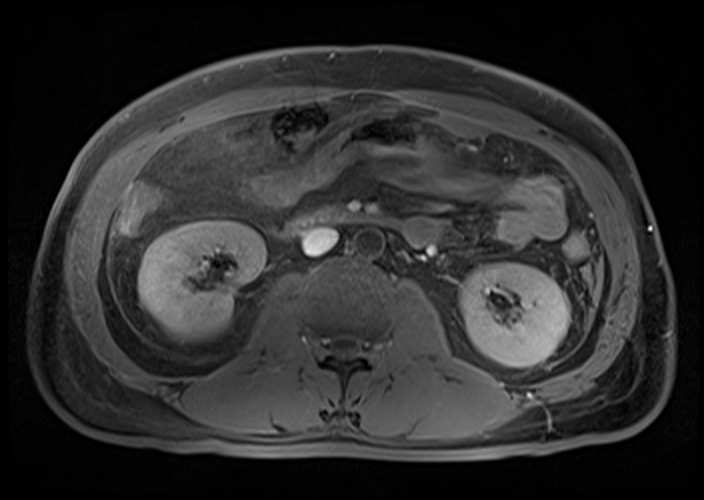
Liver MRI in the hepatobiliary phase after gadoxetic acid, transverse slice.
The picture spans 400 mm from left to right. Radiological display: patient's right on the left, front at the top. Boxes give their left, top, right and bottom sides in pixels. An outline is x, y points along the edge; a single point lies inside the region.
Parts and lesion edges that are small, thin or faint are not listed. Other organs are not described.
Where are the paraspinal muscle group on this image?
Right paraspinal muscle group: outline (296, 360) (323, 368) (339, 386) (337, 403) (331, 411) (321, 414) (321, 429) (290, 431) (276, 427) (265, 433) (238, 431) (202, 419) (186, 403) (186, 394) (196, 386) (247, 378) (280, 362) (293, 364). The left paraspinal muscle group is seen at outline (388, 362) (417, 364) (456, 384) (499, 388) (509, 394) (509, 403) (501, 421) (483, 431) (470, 431) (445, 439) (374, 435) (364, 429) (362, 416) (350, 409) (352, 382) (360, 374) (373, 376).